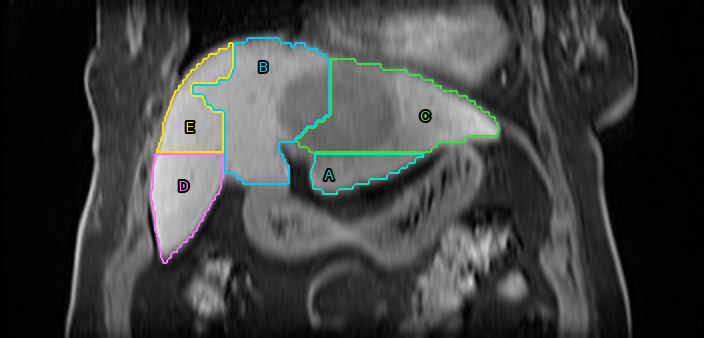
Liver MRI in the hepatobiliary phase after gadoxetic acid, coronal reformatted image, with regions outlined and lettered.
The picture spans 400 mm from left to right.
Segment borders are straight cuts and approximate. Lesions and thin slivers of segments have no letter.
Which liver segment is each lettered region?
A: segment III
B: segment IV
C: segment II
D: segment V
E: segment VIII